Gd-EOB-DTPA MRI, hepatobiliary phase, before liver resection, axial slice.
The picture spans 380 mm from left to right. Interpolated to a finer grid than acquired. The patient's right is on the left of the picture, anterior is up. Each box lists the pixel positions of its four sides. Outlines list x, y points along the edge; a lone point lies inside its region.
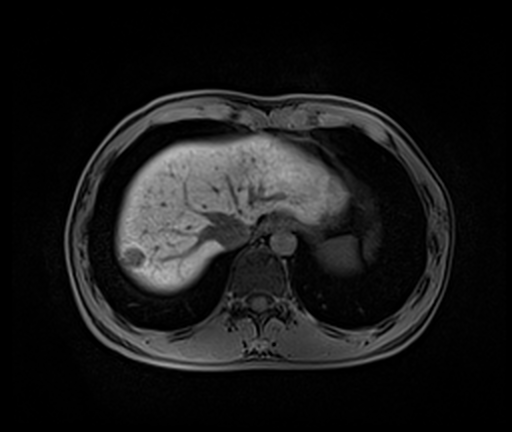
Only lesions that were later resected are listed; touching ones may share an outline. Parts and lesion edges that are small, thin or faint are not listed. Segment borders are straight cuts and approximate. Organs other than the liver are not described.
S1: outline (242, 210) (253, 210) (259, 214) (259, 217) (253, 223) (244, 223) (239, 217) (236, 217) (236, 214). S2 is seen at outline (252, 136) (267, 136) (317, 162) (337, 180) (345, 192) (343, 205) (337, 211) (324, 213) (313, 223) (302, 221) (287, 209) (272, 209) (265, 213) (258, 213) (253, 209) (240, 211) (234, 178) (226, 159) (226, 144). S4 occupies outline (188, 142) (225, 144) (225, 159) (237, 196) (237, 213) (210, 213) (150, 163) (164, 150). S7 is seen at outline (152, 234) (201, 234) (204, 240) (217, 242) (219, 251) (214, 253) (203, 264) (201, 271) (185, 285) (177, 289) (152, 289) (138, 281) (120, 263) (118, 251) (118, 236). S8: outline (146, 164) (151, 164) (209, 212) (209, 225) (201, 233) (118, 235) (124, 198) (130, 184). The hepatic lesion lies at left=120, top=248, right=145, bottom=267, located in S7, measuring 20 mm on this slice, darker than the surrounding parenchyma.